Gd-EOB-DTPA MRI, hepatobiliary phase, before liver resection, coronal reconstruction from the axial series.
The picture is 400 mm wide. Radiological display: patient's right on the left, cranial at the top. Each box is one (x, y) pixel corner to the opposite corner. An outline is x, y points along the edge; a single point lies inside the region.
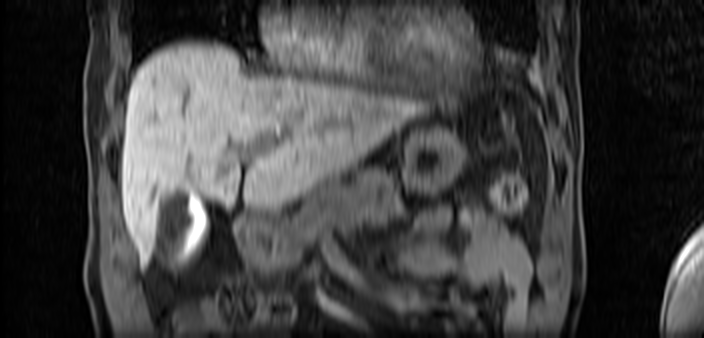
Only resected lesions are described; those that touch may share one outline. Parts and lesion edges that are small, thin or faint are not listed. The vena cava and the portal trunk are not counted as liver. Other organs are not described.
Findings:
- Liver: outline 191,37 233,48 251,79 339,85 377,100 424,100 425,109 278,210 246,209 243,168 232,205 209,200 202,189 165,189 155,217 155,230 165,236 155,239 140,273 122,199 128,91 145,58